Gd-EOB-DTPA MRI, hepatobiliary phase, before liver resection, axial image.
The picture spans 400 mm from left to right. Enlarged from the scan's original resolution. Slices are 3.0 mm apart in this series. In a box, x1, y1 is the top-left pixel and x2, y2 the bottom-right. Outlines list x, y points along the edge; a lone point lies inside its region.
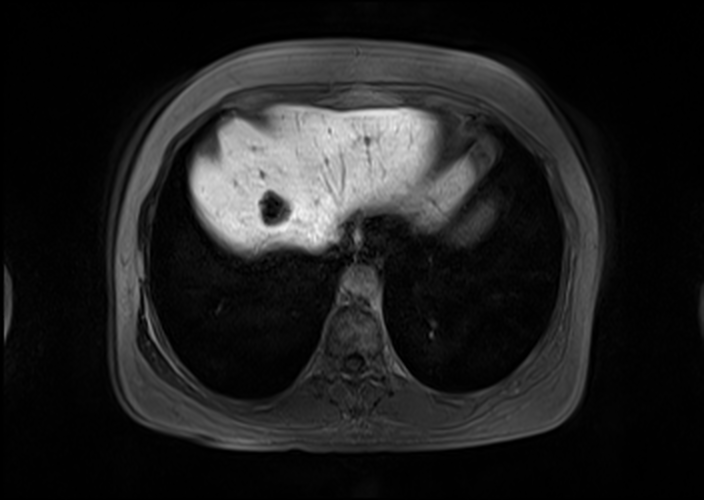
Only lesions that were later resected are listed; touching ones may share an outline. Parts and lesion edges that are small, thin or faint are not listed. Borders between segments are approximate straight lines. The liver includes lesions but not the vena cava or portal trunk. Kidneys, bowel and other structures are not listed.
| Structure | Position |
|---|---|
| liver | outline 276,108 340,114 394,108 421,112 435,128 435,147 429,163 423,166 423,181 431,186 462,162 471,179 453,207 433,221 374,203 346,211 333,235 317,245 280,239 255,247 234,247 202,223 192,201 190,174 226,124 243,120 250,126 275,128 |